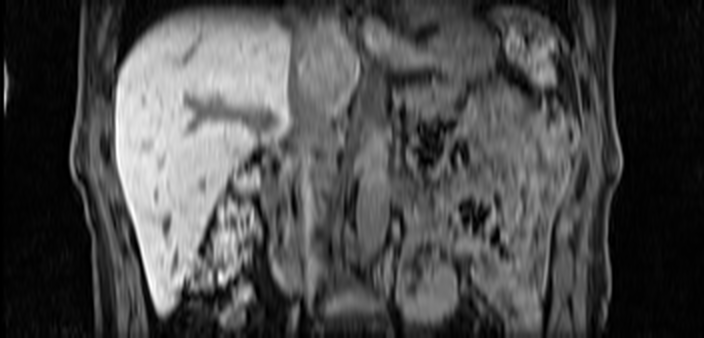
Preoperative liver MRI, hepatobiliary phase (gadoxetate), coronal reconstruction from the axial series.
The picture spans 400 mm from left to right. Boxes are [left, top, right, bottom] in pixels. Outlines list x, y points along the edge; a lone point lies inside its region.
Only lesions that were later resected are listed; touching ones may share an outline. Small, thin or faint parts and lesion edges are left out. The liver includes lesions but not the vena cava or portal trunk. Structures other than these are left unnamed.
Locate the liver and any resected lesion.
The liver lies at [114, 11, 297, 316] and [294, 32, 359, 115]. The hepatic lesion lies at [294, 37, 357, 105], 45 mm across on this slice, darker than the surrounding parenchyma.